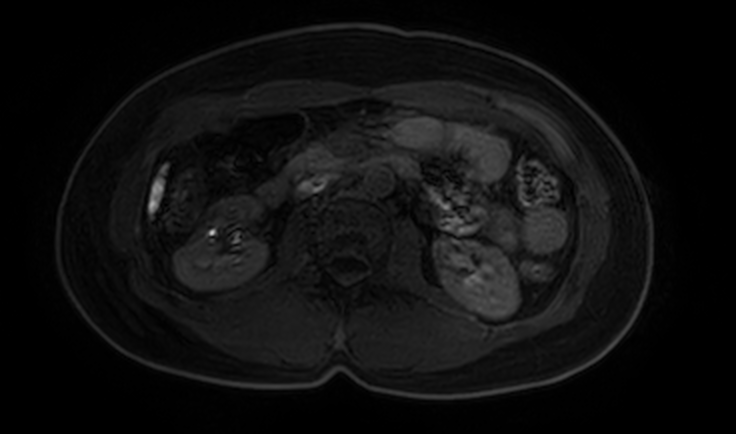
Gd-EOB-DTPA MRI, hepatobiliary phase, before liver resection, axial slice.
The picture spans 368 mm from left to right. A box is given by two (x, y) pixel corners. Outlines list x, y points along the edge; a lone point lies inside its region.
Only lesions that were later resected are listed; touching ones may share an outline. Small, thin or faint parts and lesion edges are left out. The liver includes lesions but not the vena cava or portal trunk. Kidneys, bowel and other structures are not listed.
The liver is seen at outline (170, 160) (171, 161) (169, 162) (169, 169) (167, 170) (167, 179) (165, 180) (165, 187) (163, 188) (163, 193) (161, 194) (161, 197) (159, 198) (159, 205) (157, 206) (157, 211) (150, 217) (150, 212) (148, 211) (148, 198) (150, 197) (150, 190) (152, 189) (152, 186) (154, 185) (154, 182) (156, 181) (156, 178) (158, 177) (160, 170). The right paraspinal muscle group occupies (208, 284)-(339, 363). The left paraspinal muscle group lies at (350, 298)-(489, 371).
No lesion that was later resected is cut by this slice.